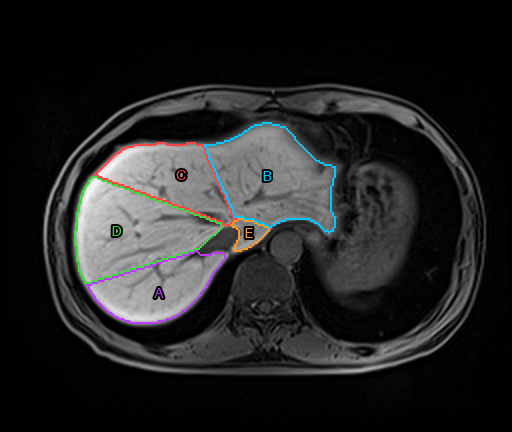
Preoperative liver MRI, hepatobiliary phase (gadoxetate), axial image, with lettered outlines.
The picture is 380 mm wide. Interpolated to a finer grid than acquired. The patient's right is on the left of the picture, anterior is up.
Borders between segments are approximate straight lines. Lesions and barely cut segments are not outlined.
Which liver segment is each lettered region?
A: segment VII
B: segment II
C: segment IV
D: segment VIII
E: segment I